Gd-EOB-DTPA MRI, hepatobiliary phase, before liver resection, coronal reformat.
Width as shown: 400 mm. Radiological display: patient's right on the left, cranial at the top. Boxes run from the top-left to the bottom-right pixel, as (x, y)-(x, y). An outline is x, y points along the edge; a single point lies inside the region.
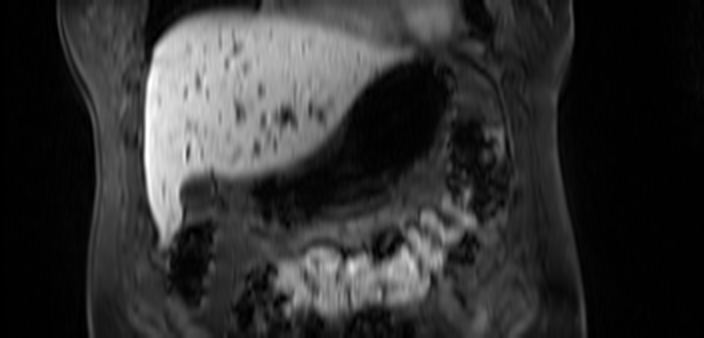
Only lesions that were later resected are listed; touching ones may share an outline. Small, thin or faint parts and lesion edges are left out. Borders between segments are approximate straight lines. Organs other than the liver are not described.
Segment II (left lateral section, superior) lies at (321, 60). Segment III (left lateral section, inferior) is seen at (294, 123). Segment IV (left medial section) lies at (215, 120). Segment V (right anterior section, inferior) lies at (164, 199). Segment VIII (right anterior section, superior) lies at (183, 39).
No resected lesion lies on this slice.